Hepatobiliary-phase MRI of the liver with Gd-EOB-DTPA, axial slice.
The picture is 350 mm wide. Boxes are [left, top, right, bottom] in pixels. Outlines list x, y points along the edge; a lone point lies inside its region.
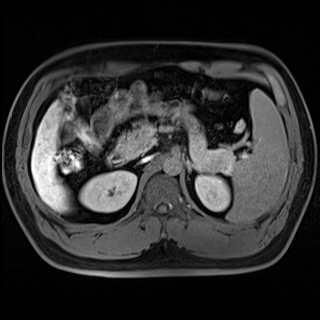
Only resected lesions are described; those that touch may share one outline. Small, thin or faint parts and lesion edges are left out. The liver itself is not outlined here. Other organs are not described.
{"spleen": "[227, 90, 287, 221]", "right paraspinal musculature": "[68, 219, 158, 258]", "left paraspinal musculature": "[168, 219, 259, 258]"}